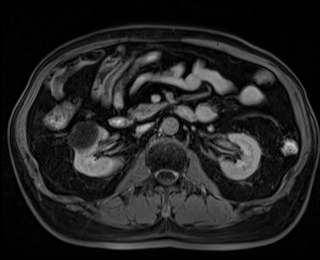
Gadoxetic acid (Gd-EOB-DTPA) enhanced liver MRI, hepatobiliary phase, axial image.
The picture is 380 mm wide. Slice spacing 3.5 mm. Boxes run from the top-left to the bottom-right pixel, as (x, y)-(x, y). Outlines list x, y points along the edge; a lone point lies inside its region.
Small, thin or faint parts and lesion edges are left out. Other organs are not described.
The right paraspinal muscle group (erector spinae) occupies (101, 192)-(162, 223). The left paraspinal muscle group (erector spinae) is seen at (171, 192)-(235, 227).